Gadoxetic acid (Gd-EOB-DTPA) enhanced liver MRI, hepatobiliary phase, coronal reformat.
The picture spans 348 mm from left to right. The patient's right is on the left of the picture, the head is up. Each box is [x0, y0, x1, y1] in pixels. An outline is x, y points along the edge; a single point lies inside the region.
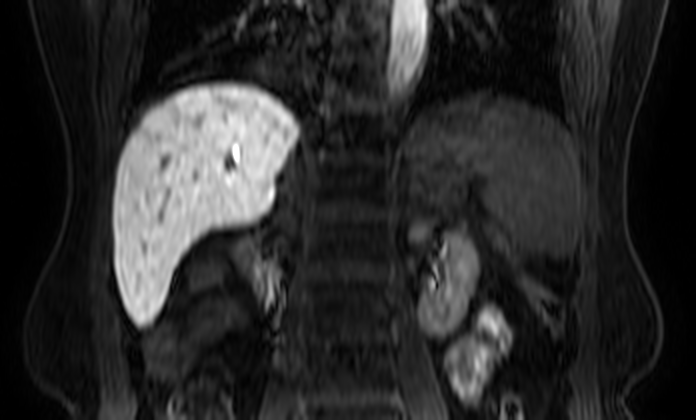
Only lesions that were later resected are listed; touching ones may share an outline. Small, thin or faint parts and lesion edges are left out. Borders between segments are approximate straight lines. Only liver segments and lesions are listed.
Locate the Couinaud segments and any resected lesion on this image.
Segment 6: [114, 160, 281, 327]. Segment 7 occupies [122, 84, 297, 159].
This slice passes through no resected lesion.